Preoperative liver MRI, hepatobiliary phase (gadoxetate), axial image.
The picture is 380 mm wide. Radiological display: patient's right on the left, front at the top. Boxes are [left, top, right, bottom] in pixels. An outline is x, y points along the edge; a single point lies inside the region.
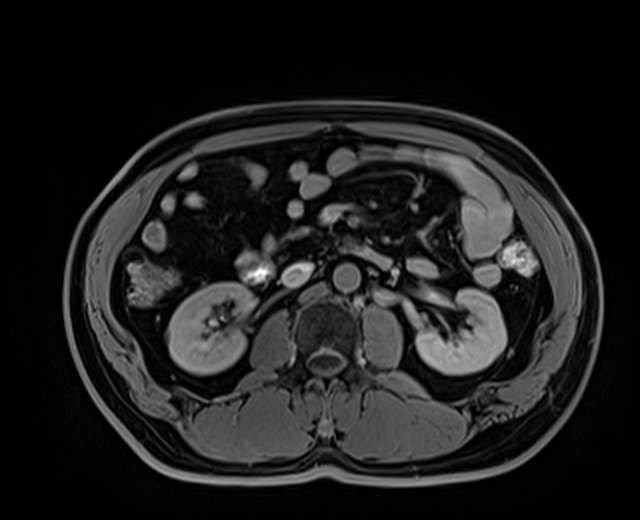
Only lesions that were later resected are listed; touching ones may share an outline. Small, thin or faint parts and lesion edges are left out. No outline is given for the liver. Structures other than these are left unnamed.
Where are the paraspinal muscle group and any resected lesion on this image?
Right paraspinal muscle group: [194, 386, 317, 457]. The left paraspinal muscle group lies at [332, 392, 465, 457].